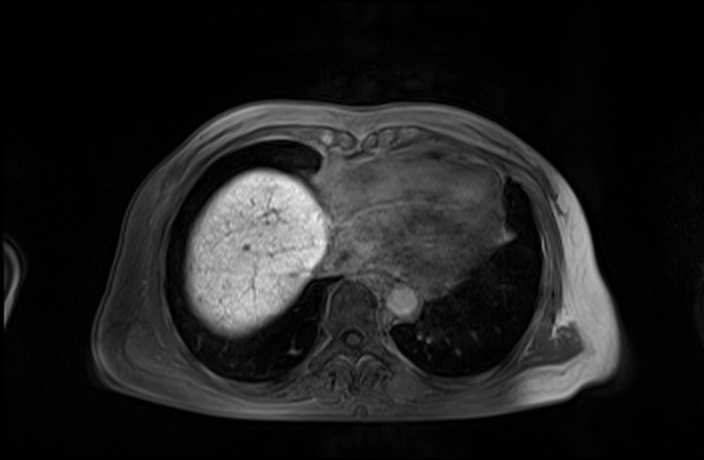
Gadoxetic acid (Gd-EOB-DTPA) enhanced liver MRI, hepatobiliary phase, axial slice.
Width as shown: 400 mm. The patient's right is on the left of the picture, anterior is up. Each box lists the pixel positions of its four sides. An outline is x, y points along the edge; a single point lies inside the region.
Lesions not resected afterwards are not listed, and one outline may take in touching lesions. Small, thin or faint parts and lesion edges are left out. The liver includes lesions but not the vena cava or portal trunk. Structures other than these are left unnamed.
The liver is seen at left=190, top=170, right=325, bottom=329.